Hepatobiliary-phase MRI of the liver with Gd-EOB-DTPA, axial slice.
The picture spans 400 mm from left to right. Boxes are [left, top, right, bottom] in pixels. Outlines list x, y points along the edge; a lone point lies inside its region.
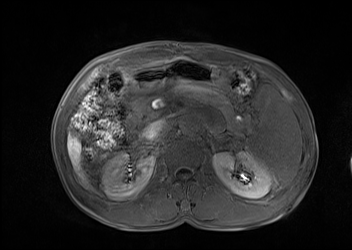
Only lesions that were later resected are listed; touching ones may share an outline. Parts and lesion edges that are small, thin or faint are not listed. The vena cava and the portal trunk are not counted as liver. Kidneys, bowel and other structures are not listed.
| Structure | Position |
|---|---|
| liver | box [67, 134, 85, 177] and point (151, 64) |
| spleen | [249, 85, 300, 184] |
| right paraspinal muscle group | [109, 187, 180, 224] |
| left paraspinal muscle group | [188, 186, 263, 222] |